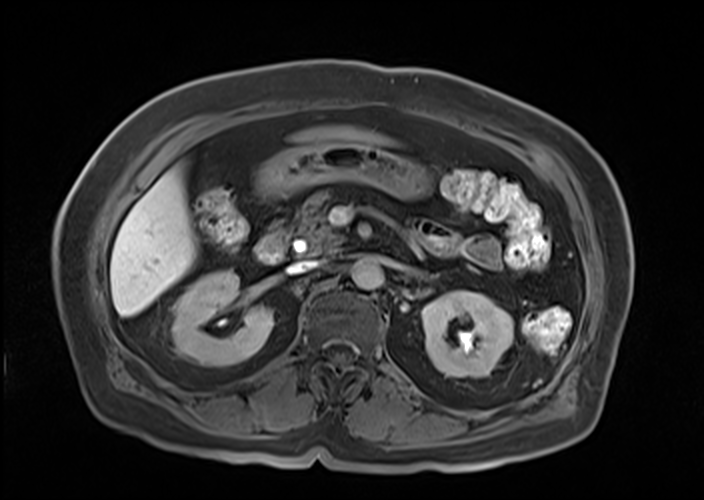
Gd-EOB-DTPA MRI, hepatobiliary phase, before liver resection, transverse slice.
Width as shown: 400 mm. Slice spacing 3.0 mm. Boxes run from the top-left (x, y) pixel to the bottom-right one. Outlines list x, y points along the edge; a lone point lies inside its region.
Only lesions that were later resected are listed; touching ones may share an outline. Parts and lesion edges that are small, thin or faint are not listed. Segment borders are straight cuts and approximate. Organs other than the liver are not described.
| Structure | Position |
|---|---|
| segment III (left lateral section, inferior) | (323, 131) |
| segment V (right anterior section, inferior) | outline 182,160 181,181 187,194 195,259 112,259 112,248 126,216 154,184 |
| segment VI (right posterior section, inferior) | outline 112,260 193,261 189,264 187,273 184,273 175,283 162,291 141,311 138,311 135,315 120,315 112,299 112,286 110,285 110,264 |